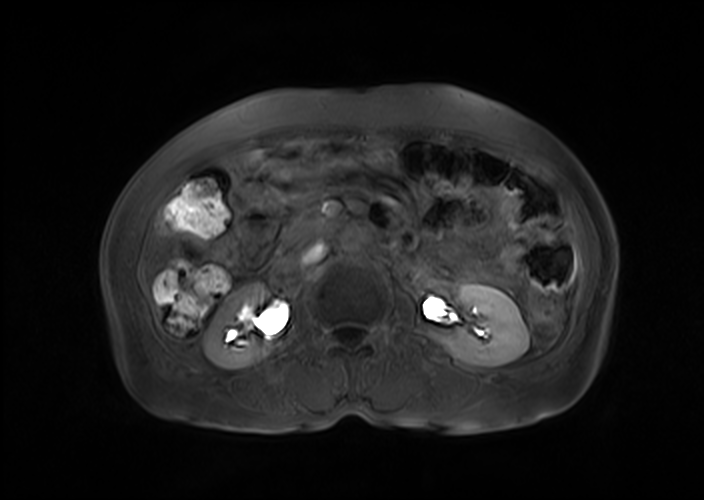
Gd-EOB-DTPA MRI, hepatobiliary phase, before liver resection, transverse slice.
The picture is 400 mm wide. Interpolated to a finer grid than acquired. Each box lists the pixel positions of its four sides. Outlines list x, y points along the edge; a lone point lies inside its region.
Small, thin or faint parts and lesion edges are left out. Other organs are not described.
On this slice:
- Right back muscle group (paraspinal): (318, 381)
- Left back muscle group (paraspinal): (424, 381)